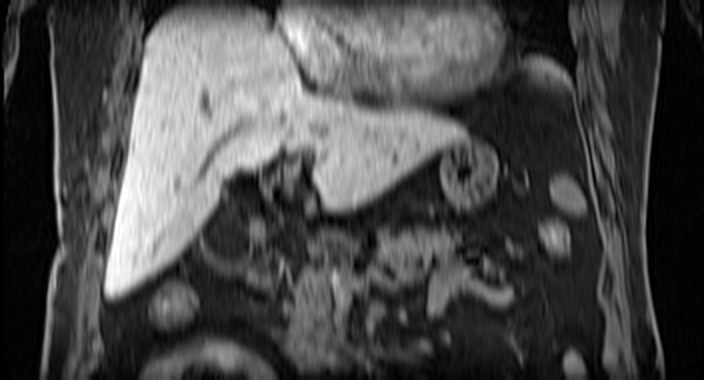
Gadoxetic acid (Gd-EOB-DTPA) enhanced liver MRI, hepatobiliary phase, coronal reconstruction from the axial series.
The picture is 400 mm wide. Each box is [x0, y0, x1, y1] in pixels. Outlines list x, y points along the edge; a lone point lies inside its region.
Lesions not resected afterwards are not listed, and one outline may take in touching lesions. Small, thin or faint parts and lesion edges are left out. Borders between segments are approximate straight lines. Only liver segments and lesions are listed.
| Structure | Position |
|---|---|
| segment II | [308, 105, 465, 189] |
| segment III | [318, 190, 383, 215] |
| segment IV | outline 286,58 301,75 305,100 339,104 313,106 311,141 319,146 307,157 275,157 254,173 234,173 250,167 250,149 231,142 230,133 266,106 286,104 |
| segment V | [104, 184, 223, 305] |
| segment VIII | [122, 0, 285, 184] |
No resected lesion lies on this slice.